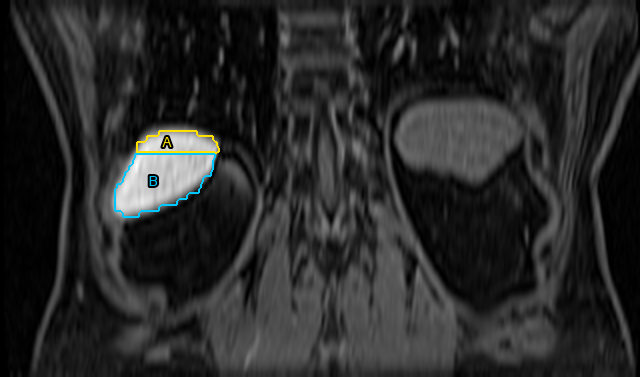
Preoperative liver MRI, hepatobiliary phase (gadoxetate), coronal reformat, with lettered outlines.
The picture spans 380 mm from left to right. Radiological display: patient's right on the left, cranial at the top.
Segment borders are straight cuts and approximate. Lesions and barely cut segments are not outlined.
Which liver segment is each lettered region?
A: segment VII
B: segment VI